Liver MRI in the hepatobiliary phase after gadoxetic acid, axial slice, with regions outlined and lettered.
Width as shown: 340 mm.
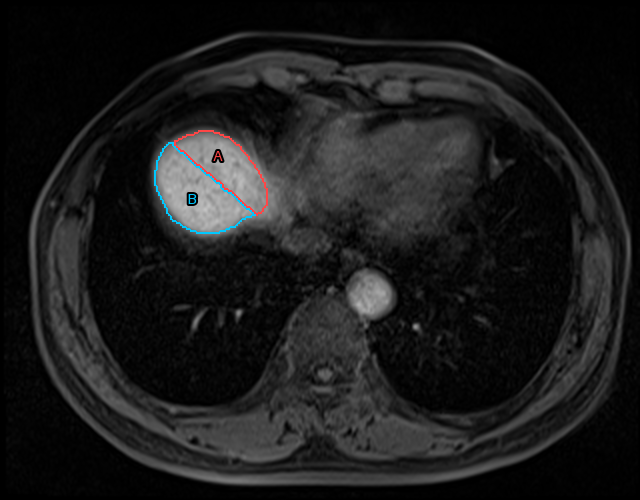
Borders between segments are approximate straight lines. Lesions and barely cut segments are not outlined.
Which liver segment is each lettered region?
A: segment IV (left medial section)
B: segment VIII (right anterior section, superior)